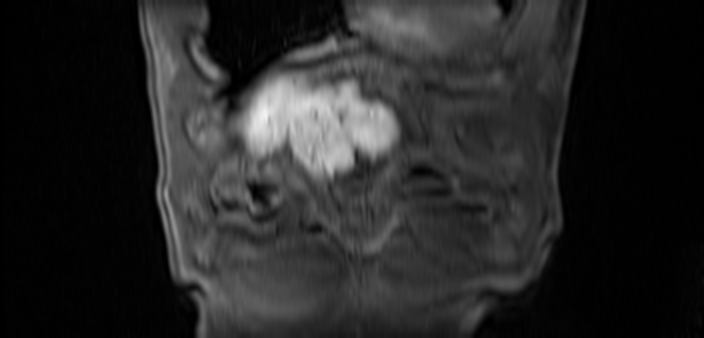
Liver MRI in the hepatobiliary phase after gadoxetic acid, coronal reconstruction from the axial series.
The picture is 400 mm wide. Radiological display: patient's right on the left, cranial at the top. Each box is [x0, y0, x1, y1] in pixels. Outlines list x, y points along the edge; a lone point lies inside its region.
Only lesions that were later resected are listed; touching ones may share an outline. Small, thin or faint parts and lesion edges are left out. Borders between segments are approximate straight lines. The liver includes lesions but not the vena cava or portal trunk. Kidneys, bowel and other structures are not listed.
The liver lies at [232, 74, 403, 189].